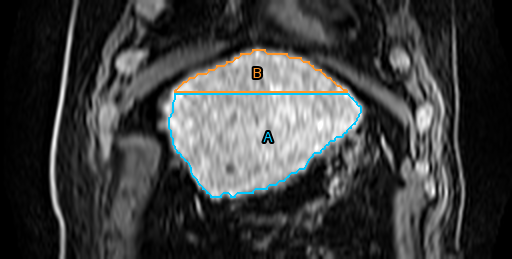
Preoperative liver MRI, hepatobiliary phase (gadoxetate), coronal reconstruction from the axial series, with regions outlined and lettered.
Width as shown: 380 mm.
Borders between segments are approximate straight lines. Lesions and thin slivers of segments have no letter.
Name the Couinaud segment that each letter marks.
A: segment III (left lateral section, inferior)
B: segment II (left lateral section, superior)